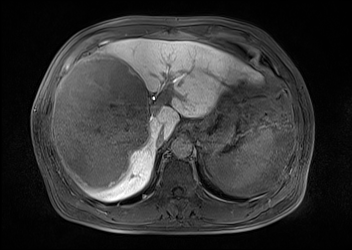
Gadoxetic acid (Gd-EOB-DTPA) enhanced liver MRI, hepatobiliary phase, transverse slice.
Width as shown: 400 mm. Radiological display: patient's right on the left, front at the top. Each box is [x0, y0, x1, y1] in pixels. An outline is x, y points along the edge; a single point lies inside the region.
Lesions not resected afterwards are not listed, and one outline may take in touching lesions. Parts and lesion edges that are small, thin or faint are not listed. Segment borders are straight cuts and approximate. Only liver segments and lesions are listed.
{"segment I": "(167, 118)", "segment II": "(200, 72)", "segment IV": "(153, 59)", "segment VII": "(128, 174)", "segment VIII": "(102, 112)", "focal liver lesion": "[55, 53, 150, 188]; lying in segment VIII; measuring 155 mm on this slice; hypointense relative to the liver"}